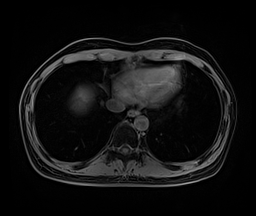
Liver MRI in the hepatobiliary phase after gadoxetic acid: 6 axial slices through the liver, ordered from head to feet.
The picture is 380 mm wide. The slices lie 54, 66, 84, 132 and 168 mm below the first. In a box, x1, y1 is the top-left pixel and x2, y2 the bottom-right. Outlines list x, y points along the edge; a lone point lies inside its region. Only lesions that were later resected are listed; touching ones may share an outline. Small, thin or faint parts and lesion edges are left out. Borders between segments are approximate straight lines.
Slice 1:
Shows segments 7 and 8.
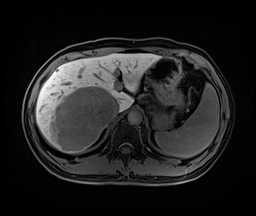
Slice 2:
Shows segments 1, 3, 4, 7 and 8. Focal liver lesion at x1=50 y1=87 x2=117 y2=150, located in segment 7 with extension into segment 8, 112 mm across on this slice, hypointense to the surrounding liver.
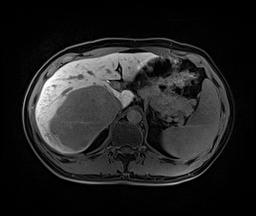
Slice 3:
Shows segments 1, 3, 4, 7 and 8. Focal liver lesion at x1=49 y1=85 x2=118 y2=150, lying in segment 7, partly also segment 8, 110 mm across on this slice, darker than the surrounding parenchyma.
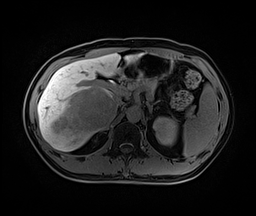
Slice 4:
Shows segments 3, 4, 5 and 6. Focal liver lesion at x1=52 y1=88 x2=115 y2=134, in segment 6, partly also segment 5, measuring 101 mm on this slice, darker than the surrounding parenchyma.
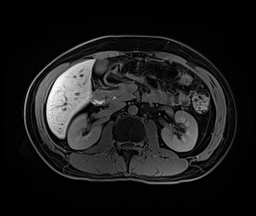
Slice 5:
Shows segments 5 and 6.
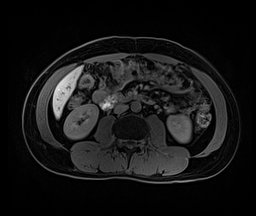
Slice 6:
Shows the liver.
Summary: focal liver lesion in segment 7, partly also segments 8 and 6, up to 115 mm across; later resected. Pathology after resection: hepatocellular carcinoma. Non-tumoral liver on pathology: fibrosis or cirrhosis.